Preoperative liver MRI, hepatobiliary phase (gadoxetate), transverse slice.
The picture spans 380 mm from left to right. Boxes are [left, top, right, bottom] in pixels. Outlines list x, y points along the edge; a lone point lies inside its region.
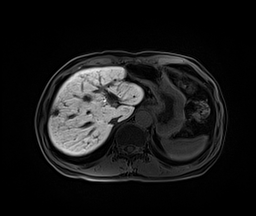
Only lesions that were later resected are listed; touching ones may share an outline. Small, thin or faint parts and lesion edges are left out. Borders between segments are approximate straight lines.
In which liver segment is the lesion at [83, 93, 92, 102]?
Segments 4 and 8.
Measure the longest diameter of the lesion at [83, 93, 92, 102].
About 16 mm.
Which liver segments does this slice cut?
Segments 1, 3, 4, 7 and 8.
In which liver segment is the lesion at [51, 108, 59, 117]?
Segment 8.
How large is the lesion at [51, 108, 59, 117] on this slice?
About 16 mm.
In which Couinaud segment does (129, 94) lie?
Segment 3.
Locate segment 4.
Outline 90,68 103,69 108,84 107,86 109,87 110,91 105,89 104,96 106,101 113,107 111,109 63,86 63,84 75,73.